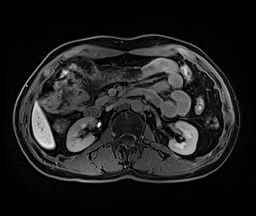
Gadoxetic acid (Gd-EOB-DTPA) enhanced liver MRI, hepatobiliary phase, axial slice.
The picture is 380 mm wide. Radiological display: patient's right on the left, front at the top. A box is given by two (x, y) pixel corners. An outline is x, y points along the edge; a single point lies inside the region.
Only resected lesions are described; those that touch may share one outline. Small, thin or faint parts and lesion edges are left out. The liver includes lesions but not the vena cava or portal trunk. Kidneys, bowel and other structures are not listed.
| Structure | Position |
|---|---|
| liver | outline (35, 103) (40, 108) (41, 112) (43, 114) (49, 127) (54, 142) (54, 146) (51, 148) (43, 146) (34, 135) (32, 125) (32, 113) |
| right paraspinal musculature | outline (105, 147) (112, 150) (115, 159) (115, 151) (119, 152) (122, 161) (118, 160) (117, 164) (120, 165) (120, 169) (106, 171) (102, 168) (98, 173) (87, 173) (65, 165) (67, 160) (83, 154) (88, 154) (91, 161) (91, 153) |
| left paraspinal musculature | outline (143, 149) (152, 150) (160, 154) (162, 161) (172, 157) (180, 161) (188, 162) (189, 166) (188, 168) (176, 172) (161, 174) (136, 169) (133, 167) (135, 161) (129, 159) (129, 154) (137, 154) (136, 157) (140, 158) |
No lesion that was later resected is cut by this slice.